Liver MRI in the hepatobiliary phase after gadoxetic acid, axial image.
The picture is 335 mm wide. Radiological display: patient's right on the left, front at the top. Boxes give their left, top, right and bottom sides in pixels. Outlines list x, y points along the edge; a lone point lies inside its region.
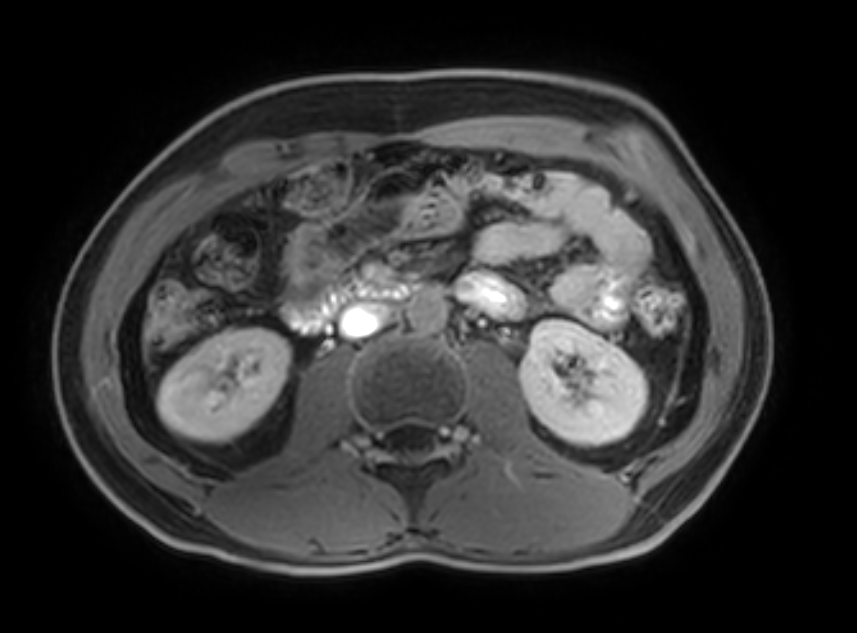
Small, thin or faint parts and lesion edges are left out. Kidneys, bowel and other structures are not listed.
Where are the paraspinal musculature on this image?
The right paraspinal musculature occupies left=211, top=445, right=407, bottom=550. Left paraspinal musculature: left=421, top=446, right=630, bottom=551.